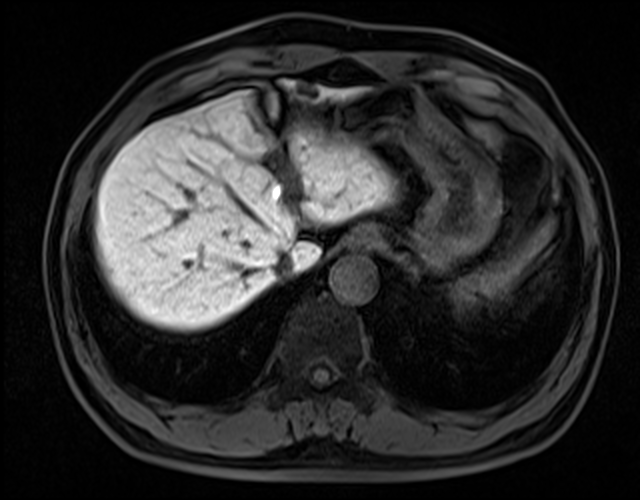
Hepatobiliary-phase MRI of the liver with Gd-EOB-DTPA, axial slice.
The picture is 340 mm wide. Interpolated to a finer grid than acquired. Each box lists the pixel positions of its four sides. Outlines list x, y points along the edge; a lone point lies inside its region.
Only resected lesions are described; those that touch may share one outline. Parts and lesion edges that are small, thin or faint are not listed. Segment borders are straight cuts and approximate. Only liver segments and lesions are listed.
{"segment 1": "(304, 253)", "segment 3": "(339, 179)", "segment 4": "(228, 137)", "segment 7": "(186, 300)", "segment 8": "(154, 208)", "lesion": "left=294, top=82, right=319, bottom=99; lying in segment 3; longest diameter 15 mm here"}